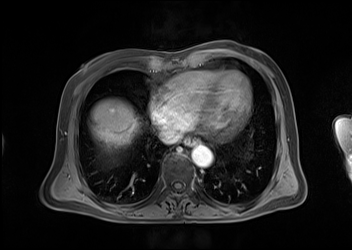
Gd-EOB-DTPA MRI, hepatobiliary phase, before liver resection: 9 axial slices through the liver, ordered from head to feet.
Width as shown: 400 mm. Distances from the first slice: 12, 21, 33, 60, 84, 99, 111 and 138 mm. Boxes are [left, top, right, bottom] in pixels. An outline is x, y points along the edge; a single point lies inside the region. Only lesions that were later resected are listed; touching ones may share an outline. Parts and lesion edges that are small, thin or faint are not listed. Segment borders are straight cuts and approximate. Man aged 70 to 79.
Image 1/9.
Cuts the liver. Liver lesion at [93, 99, 133, 131], 48 mm across on this slice.
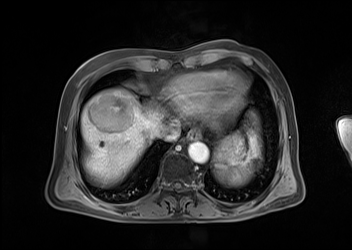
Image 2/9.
Cuts Couinaud segments IV, VII and VIII. Liver lesion at [88, 94, 136, 134], located in Couinaud segment VIII, extending into Couinaud segment IV, measuring 57 mm on this slice, darker than the surrounding parenchyma.
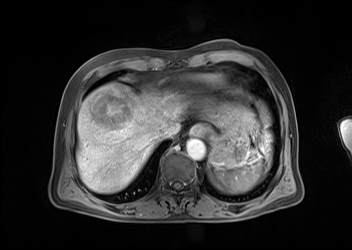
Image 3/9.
Cuts Couinaud segments I, II, IV, VII and VIII. Liver lesion at [90, 89, 134, 129], located in Couinaud segment VIII with extension into Couinaud segment IV, measuring 52 mm on this slice.
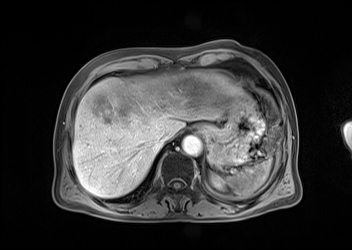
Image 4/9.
Cuts Couinaud segments I, II, IV, VII and VIII. Liver lesion at [93, 94, 113, 124] and [118, 96, 130, 115], in Couinaud segment VIII, 36 mm across on this slice (largest piece).
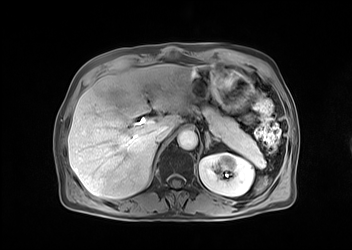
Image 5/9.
Cuts Couinaud segments III, IV, V and VI.
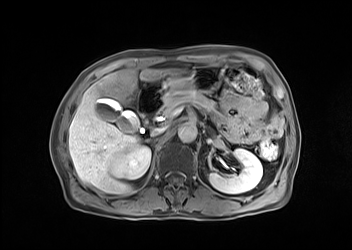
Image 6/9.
Cuts Couinaud segments III, IV, V and VI.
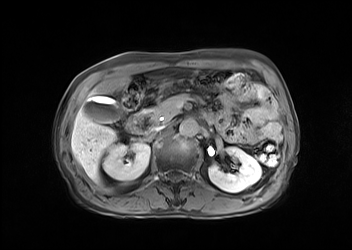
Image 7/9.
Cuts Couinaud segments IV, V and VI.
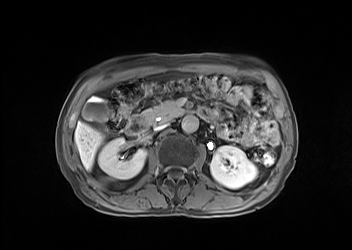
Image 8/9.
Cuts the liver.
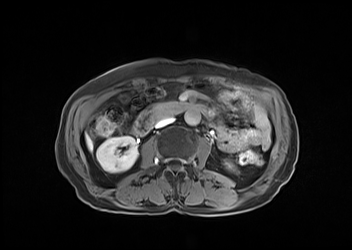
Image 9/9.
Cuts the liver.
Summary: liver lesion in Couinaud segment VIII, extending into Couinaud segment IV, up to 57 mm across; later resected. Pathology after resection: hepatocellular carcinoma. Pathology of the surrounding liver: fibrosis or cirrhosis.